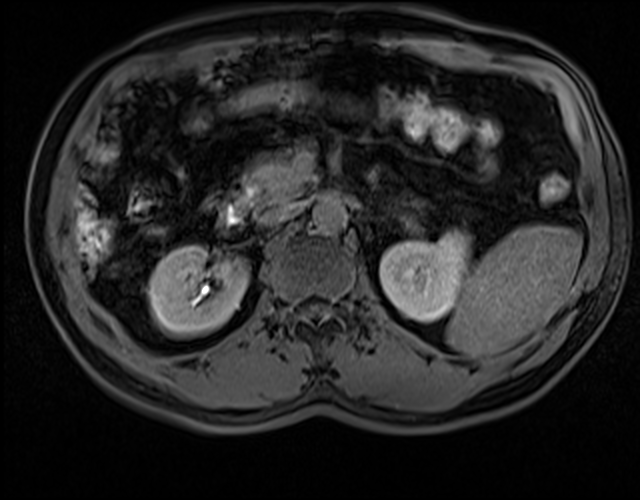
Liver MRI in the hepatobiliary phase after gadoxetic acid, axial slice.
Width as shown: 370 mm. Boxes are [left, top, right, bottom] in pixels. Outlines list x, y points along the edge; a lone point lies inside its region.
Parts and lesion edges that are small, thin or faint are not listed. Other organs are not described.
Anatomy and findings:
- Spleen: [448, 228, 575, 355]
- Right paraspinal musculature: [170, 332, 311, 405]
- Left paraspinal musculature: [324, 338, 477, 403]